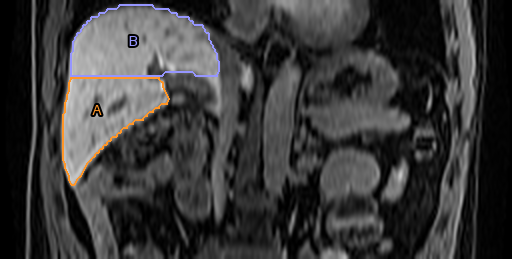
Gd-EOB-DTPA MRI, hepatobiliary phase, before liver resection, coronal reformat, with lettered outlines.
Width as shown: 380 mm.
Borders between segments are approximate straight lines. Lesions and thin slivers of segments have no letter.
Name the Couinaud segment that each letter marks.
A: Couinaud segment V
B: Couinaud segment VIII